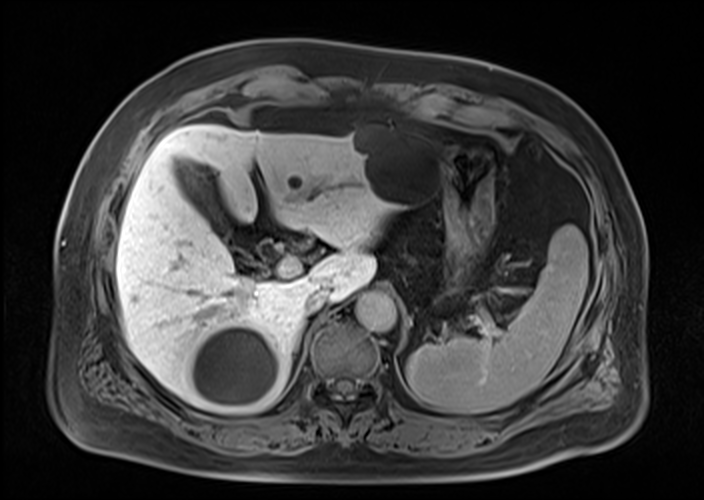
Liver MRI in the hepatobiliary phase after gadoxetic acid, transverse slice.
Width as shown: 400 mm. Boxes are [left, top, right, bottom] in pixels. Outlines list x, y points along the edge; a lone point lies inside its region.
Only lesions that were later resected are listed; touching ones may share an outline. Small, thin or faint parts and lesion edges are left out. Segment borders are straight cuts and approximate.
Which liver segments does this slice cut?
Segments I, III, IV, V and VI.
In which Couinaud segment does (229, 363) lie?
Segment VI.
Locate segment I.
Outline 342,252 371,254 375,258 375,273 371,279 339,303 330,303 323,289 304,299 294,282 326,256.
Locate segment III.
Outline 370,124 381,124 390,130 427,140 439,156 437,191 421,205 388,213 379,224 375,241 363,249 334,249 315,231 278,223 270,211 268,184 256,159 256,132 339,138.
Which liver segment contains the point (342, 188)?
Segment III.
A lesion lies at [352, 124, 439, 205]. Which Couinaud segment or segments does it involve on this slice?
Segment III.
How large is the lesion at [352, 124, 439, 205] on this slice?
About 57 mm.
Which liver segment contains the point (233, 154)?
Segment IV.
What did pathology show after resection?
Hepatic cyst.